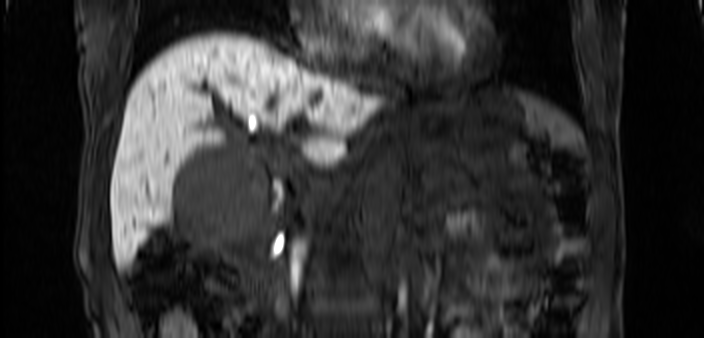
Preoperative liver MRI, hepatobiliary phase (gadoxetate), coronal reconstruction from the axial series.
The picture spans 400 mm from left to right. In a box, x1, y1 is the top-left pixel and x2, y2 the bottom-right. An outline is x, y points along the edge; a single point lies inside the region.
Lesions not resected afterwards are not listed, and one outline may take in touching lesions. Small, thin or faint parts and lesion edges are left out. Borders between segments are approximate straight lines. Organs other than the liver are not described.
{"S1": "(325, 148)", "S2": "(337, 105)", "S4": "(298, 92)", "S5": "(220, 190)", "S8": "(220, 80)", "hepatic lesion": "x1=170 y1=143 x2=269 y2=237; located in S5; longest diameter 62 mm here; hypointense to the surrounding liver"}